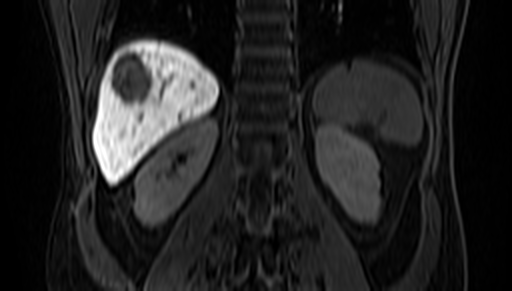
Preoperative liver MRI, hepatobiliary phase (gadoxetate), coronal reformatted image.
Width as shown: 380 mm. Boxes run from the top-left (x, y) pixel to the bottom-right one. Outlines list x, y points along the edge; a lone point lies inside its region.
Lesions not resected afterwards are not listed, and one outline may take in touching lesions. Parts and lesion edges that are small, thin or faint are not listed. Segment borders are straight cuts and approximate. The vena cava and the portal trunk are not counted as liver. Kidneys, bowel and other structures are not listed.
On this slice:
- Liver: (94, 40) to (217, 181)
- Spleen: (312, 57) to (423, 144)
- Hepatic lesion: (110, 49) to (153, 104); located in S6 and S7; 44 mm across on this slice; darker than the surrounding parenchyma